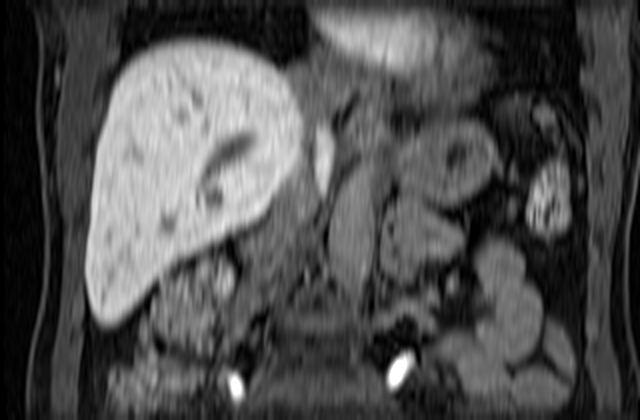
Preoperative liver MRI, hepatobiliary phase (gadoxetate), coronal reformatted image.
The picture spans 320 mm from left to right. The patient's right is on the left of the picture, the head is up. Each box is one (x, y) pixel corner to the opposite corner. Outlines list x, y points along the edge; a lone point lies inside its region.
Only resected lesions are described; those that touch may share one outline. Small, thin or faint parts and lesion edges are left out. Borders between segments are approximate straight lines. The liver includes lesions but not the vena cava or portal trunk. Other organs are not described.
The liver is seen at outline 163,42 232,42 241,56 256,56 267,70 282,77 287,89 295,92 307,127 293,162 299,173 291,174 288,168 279,174 268,209 229,230 222,244 209,244 194,258 173,258 124,321 116,328 99,328 86,278 96,127 112,85 120,82 128,64 147,49 160,49 and outline 317,119 323,126 330,126 333,134 333,173 329,176 329,187 324,195 318,187 312,152 312,134 318,131.
No resected lesion lies on this slice.